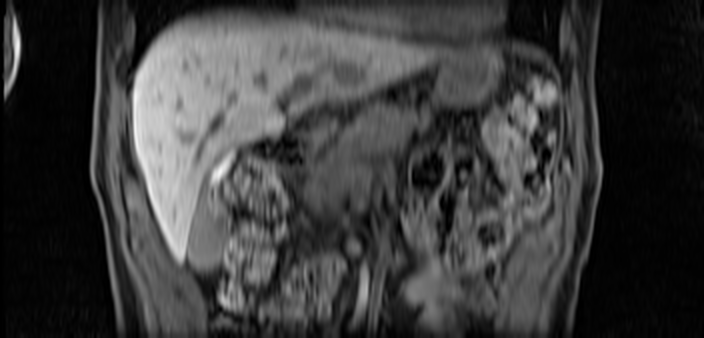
Preoperative liver MRI, hepatobiliary phase (gadoxetate), coronal reformat.
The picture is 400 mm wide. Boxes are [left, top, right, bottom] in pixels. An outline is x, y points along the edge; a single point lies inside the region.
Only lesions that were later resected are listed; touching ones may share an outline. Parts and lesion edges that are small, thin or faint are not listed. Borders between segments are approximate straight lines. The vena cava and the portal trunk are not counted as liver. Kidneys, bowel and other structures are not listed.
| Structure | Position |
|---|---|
| liver | outline 185,16 294,16 316,26 319,32 390,37 393,42 410,42 413,48 443,51 420,68 395,78 386,89 307,105 300,115 288,115 276,136 261,136 258,142 223,152 219,162 205,170 185,257 177,263 152,209 146,175 136,157 132,85 148,48 161,32 |
| liver lesion | [334, 63, 369, 89]; measuring 21 mm on this slice; hypointense to the surrounding liver |